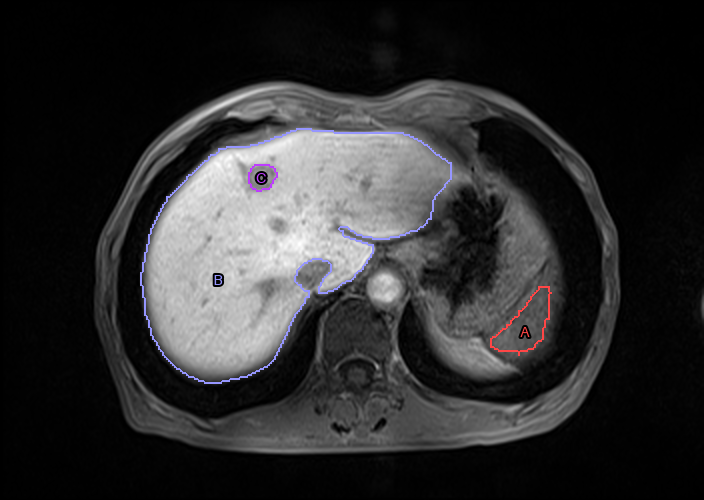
Preoperative liver MRI, hepatobiliary phase (gadoxetate), transverse slice, with regions outlined and lettered.
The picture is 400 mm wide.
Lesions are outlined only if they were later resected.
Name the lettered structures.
A: spleen
B: liver
C: hepatic lesion (later resected)